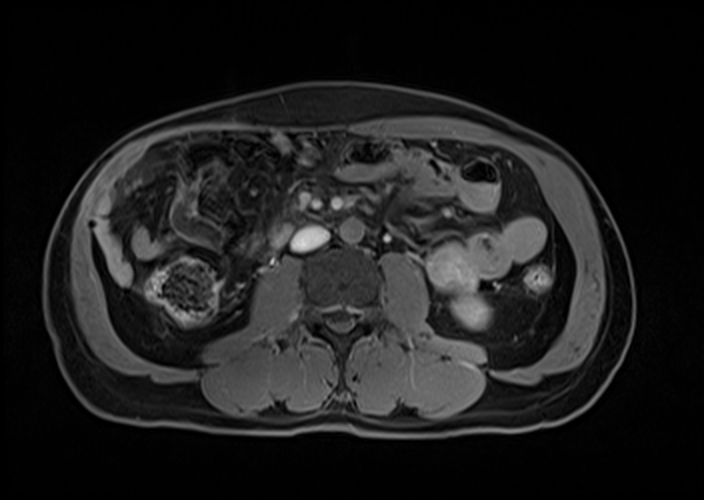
Liver MRI in the hepatobiliary phase after gadoxetic acid, transverse slice.
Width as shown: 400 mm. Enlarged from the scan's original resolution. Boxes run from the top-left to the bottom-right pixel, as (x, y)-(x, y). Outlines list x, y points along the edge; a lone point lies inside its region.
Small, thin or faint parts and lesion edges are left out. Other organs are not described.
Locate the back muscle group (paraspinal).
The right back muscle group (paraspinal) lies at (202, 332)-(335, 413). Left back muscle group (paraspinal): (344, 332)-(485, 417).